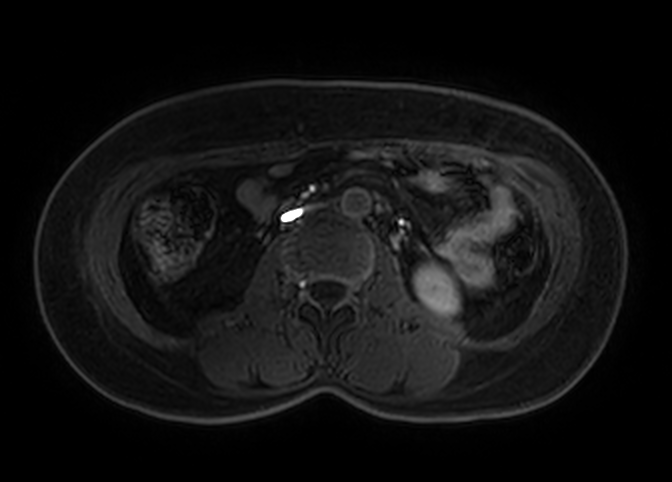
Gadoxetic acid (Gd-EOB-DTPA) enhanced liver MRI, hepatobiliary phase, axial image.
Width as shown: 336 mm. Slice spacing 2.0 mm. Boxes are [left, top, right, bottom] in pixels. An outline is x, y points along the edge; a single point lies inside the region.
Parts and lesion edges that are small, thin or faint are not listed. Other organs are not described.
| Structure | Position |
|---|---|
| right paraspinal muscle group | outline 254,324 277,332 290,348 294,324 309,330 317,340 317,357 305,356 309,364 305,375 287,385 264,385 250,369 247,381 238,381 235,387 210,383 202,373 200,348 |
| left paraspinal muscle group | outline 364,322 384,332 427,328 455,348 461,367 447,385 423,395 404,389 401,379 396,379 387,391 352,383 354,356 348,353 347,359 342,359 336,342 342,334 351,334 |